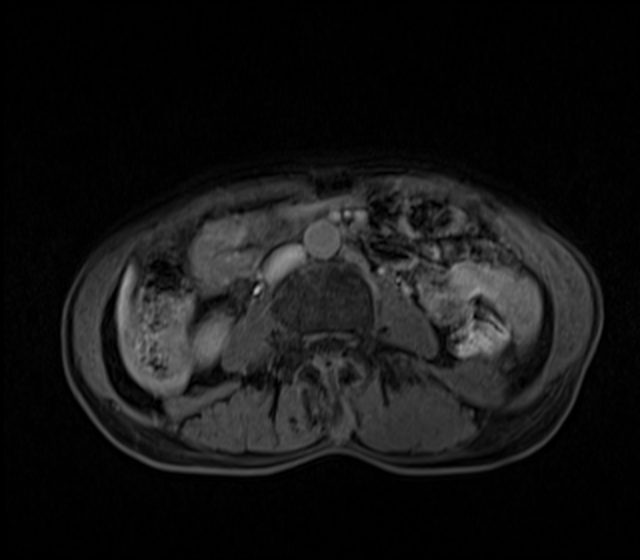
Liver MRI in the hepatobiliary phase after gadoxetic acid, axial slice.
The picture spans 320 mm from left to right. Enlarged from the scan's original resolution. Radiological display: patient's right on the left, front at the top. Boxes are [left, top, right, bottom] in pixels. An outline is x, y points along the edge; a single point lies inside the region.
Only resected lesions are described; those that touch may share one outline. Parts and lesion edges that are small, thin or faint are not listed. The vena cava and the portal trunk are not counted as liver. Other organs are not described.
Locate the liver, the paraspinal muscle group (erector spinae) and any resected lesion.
The liver lies at (127, 285). The right paraspinal muscle group (erector spinae) is seen at [182, 386, 319, 451]. The left paraspinal muscle group (erector spinae) lies at [352, 382, 473, 449].
No lesion that was later resected is cut by this slice.